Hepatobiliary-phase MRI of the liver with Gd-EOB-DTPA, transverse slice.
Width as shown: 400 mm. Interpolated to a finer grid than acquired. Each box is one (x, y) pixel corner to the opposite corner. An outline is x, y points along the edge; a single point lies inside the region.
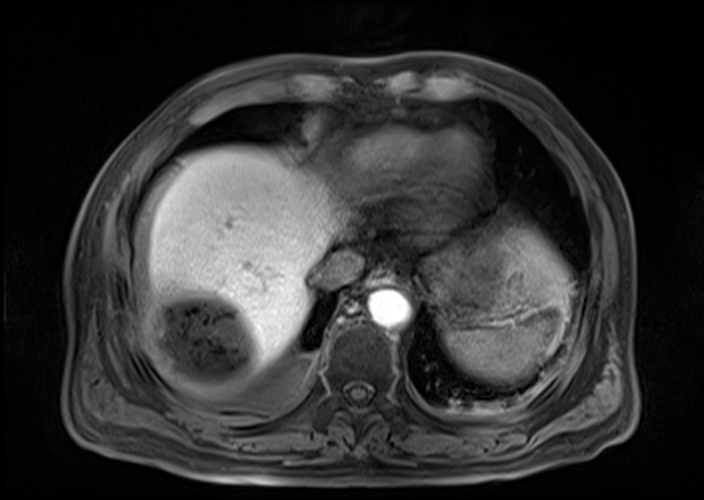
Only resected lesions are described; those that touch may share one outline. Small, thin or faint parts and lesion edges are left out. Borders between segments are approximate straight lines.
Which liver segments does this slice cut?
Segments IV, VII and VIII.
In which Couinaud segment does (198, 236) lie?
Segment VIII.
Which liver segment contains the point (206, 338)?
Segment VII.
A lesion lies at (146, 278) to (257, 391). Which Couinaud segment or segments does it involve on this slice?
Segment VII.
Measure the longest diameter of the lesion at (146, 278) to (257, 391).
About 69 mm.